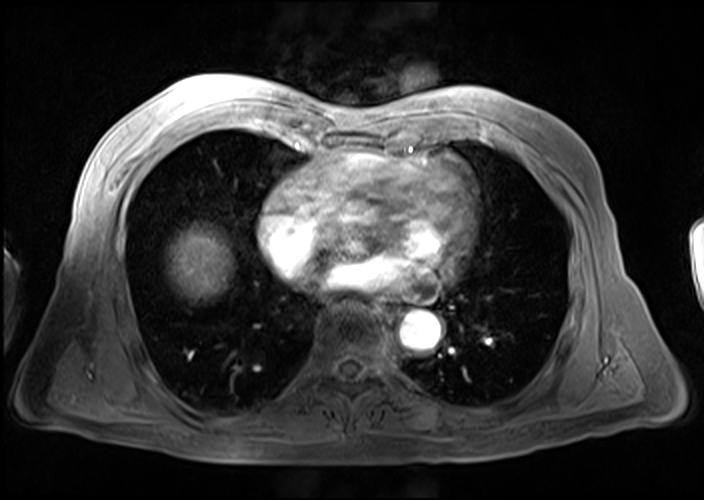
Hepatobiliary-phase MRI of the liver with Gd-EOB-DTPA, transverse slice.
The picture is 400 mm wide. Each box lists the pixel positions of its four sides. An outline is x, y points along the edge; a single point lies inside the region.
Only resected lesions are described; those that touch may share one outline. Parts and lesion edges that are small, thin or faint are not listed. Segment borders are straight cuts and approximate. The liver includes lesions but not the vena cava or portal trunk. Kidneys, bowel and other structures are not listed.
The liver lies at left=166, top=228, right=235, bottom=301.
This slice passes through no resected lesion.